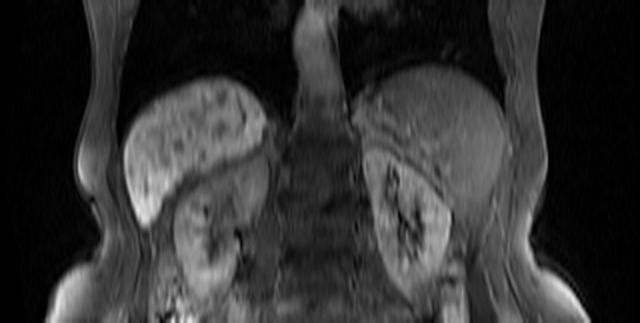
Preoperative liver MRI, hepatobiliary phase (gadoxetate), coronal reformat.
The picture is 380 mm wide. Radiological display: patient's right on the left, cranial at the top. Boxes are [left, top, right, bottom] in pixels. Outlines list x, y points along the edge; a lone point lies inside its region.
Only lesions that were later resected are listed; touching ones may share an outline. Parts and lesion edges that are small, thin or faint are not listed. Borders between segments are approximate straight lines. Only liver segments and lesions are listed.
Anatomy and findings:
- Segment VI: (160, 149)
- Segment VII: (203, 98)